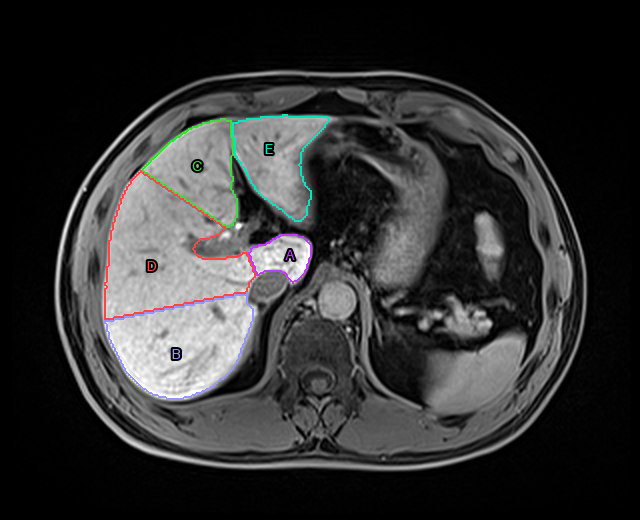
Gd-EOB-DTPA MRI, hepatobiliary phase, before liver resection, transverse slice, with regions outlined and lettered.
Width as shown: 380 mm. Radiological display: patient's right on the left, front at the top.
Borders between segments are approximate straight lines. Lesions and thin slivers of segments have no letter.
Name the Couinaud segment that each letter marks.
A: segment 1
B: segment 7
C: segment 4
D: segment 8
E: segment 3